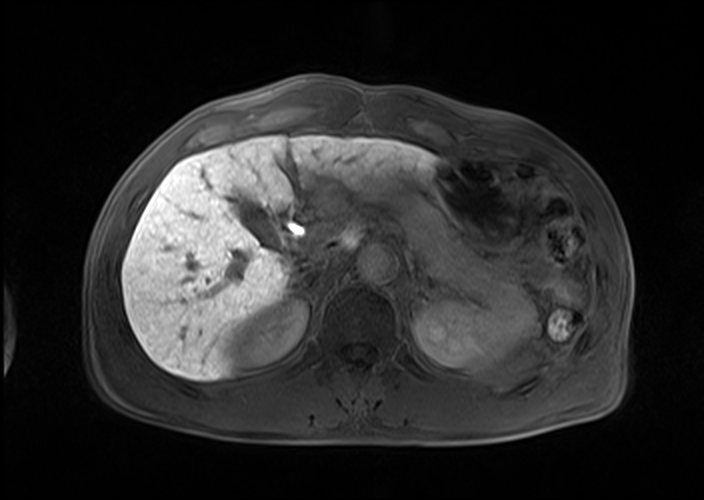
Gadoxetic acid (Gd-EOB-DTPA) enhanced liver MRI, hepatobiliary phase, axial image.
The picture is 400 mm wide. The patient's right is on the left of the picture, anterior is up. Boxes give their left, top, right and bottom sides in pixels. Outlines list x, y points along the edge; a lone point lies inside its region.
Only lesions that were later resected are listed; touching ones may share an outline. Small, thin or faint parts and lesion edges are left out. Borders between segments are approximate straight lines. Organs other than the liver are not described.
S1 is seen at outline (352, 224) (355, 224) (356, 226) (359, 226) (359, 229) (361, 230) (361, 233) (363, 234) (363, 237) (359, 240) (359, 243) (353, 249) (348, 249) (340, 241) (340, 234) (348, 226) (351, 226). S3 is seen at outline (298, 134) (403, 140) (437, 154) (439, 165) (429, 185) (387, 195) (358, 195) (344, 187) (345, 201) (341, 209) (331, 215) (322, 215) (314, 203) (316, 188) (302, 191) (292, 159) (290, 136). S4 lies at outline (276, 134) (285, 134) (289, 138) (283, 171) (293, 188) (289, 207) (277, 213) (268, 213) (253, 199) (236, 197) (192, 159) (194, 152) (206, 148). S5 lies at outline (184, 156) (189, 156) (237, 198) (233, 202) (233, 211) (249, 233) (287, 260) (289, 281) (283, 291) (278, 293) (130, 243) (148, 198). S6 occupies outline (128, 242) (277, 292) (279, 299) (242, 321) (225, 344) (235, 377) (213, 381) (184, 379) (164, 371) (144, 353) (128, 323) (122, 297) (122, 260). Hepatic lesion: left=314, top=178, right=345, bottom=215, located in S3, 22 mm across on this slice, hypointense relative to the liver.